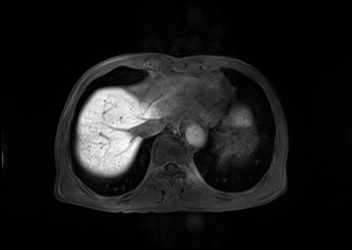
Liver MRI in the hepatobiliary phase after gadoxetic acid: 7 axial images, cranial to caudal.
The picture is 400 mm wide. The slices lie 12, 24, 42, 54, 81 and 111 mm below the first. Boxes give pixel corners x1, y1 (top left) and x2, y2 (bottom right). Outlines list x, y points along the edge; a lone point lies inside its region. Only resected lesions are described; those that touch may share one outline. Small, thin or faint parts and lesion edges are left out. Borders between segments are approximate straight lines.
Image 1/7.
Seen here: segments IV, VII and VIII.
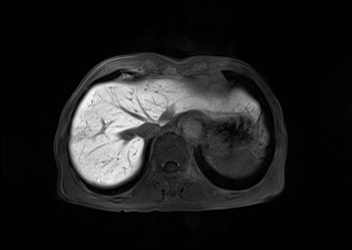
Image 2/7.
Seen here: segments II, IV, VII and VIII.
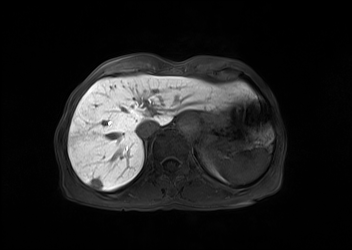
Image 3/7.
Seen here: segments I, II, IV, VII and VIII. Lesion at x1=90 y1=177 x2=102 y2=187, lying in segment VII, 16 mm across on this slice, darker than the surrounding parenchyma.
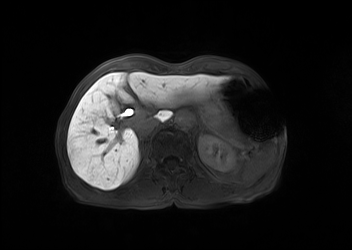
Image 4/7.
Seen here: segments I, III, IV, V and VI.
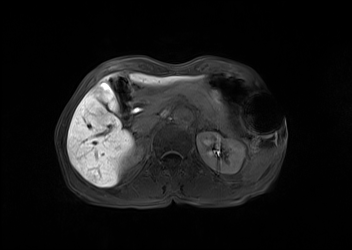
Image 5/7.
Seen here: segments III, V and VI.
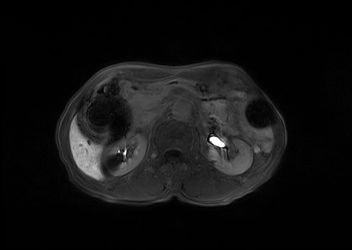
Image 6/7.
Seen here: the liver.
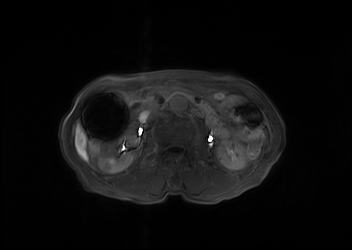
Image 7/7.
Seen here: the liver.
Summary: lesion in segment VII, up to 17 mm across; later resected.